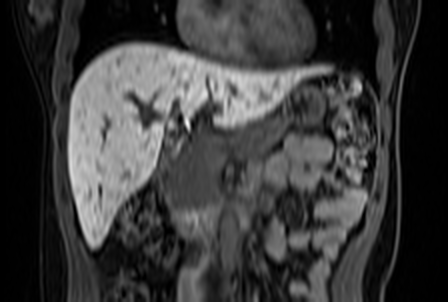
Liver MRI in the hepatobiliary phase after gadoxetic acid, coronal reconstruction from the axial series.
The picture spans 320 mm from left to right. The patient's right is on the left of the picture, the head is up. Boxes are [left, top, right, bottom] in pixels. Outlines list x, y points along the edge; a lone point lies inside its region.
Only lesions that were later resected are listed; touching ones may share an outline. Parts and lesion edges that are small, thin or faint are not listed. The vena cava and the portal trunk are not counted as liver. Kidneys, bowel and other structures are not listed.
Liver: outline 123,42 156,42 219,67 283,71 322,63 333,70 307,74 260,121 217,125 214,114 222,106 215,100 201,104 195,112 171,108 141,116 141,122 161,122 163,127 155,166 117,206 99,246 90,246 70,179 70,101 82,72 105,50.